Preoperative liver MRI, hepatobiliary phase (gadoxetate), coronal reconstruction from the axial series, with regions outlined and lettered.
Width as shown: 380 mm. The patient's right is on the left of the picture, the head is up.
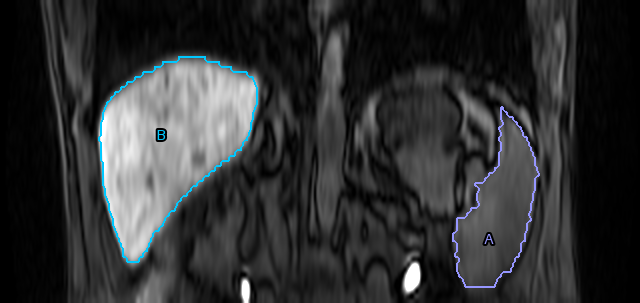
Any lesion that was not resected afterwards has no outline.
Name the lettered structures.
A: spleen
B: liver